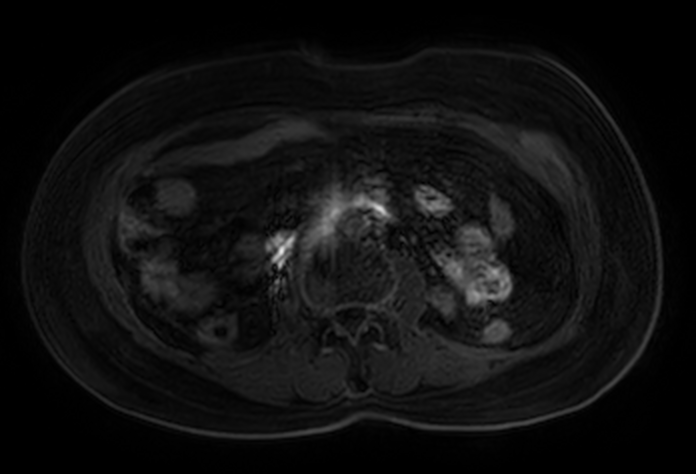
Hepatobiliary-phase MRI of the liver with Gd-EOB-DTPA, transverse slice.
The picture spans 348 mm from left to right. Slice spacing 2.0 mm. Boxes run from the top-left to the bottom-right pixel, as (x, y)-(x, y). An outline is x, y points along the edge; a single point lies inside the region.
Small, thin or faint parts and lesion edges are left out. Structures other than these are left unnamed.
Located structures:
- Right paraspinal muscle group: (222, 340)-(343, 403)
- Left paraspinal muscle group: (372, 334)-(485, 393)